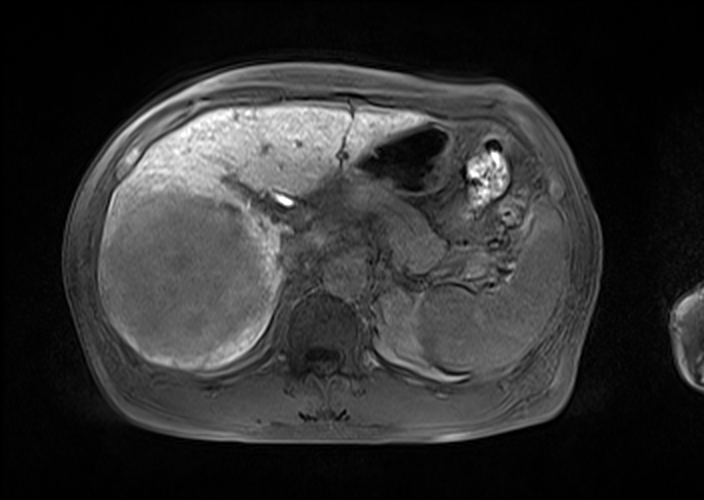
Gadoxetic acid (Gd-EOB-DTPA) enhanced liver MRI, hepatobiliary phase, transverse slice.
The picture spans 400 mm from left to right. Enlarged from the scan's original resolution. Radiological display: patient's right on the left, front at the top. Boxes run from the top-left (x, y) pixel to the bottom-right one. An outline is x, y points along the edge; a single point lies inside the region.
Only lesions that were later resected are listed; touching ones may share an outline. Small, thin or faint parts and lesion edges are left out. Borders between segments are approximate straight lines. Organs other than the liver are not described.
{"segment III": "outline 360,110 415,112 437,116 441,121 376,143 359,159 346,161 344,138 352,127 352,112", "segment IV": "outline 250,106 341,106 349,112 351,127 335,154 339,173 311,195 296,197 285,191 274,191 238,115 238,110", "segment VII": "outline 146,154 279,248 279,287 273,315 247,351 229,363 174,365 138,351 114,327 98,297 98,252 104,239 108,208 114,197 112,192 140,165", "segment VIII": "outline 218,108 237,110 269,178 275,192 277,217 281,220 281,241 277,245 146,153 168,132", "hepatic lesion": "(104, 192) to (269, 361); in segment VII; 100 mm across on this slice; hypointense to the surrounding liver"}